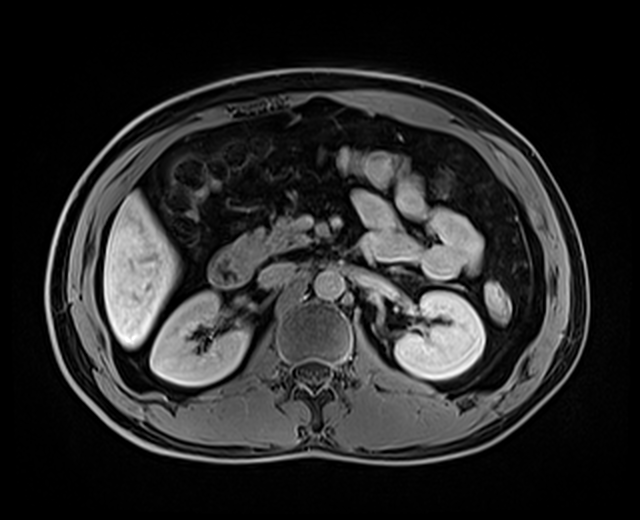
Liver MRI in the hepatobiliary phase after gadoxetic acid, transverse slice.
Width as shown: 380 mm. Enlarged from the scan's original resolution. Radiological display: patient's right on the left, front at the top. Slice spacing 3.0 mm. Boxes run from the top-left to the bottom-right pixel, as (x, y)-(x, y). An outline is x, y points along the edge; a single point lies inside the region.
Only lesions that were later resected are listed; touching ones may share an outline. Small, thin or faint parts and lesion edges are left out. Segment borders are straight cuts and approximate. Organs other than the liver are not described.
On this slice:
- Segment 5: outline (130, 194) (141, 198) (155, 227) (171, 248) (175, 262) (173, 279) (161, 301) (106, 303) (106, 246) (114, 218)
- Segment 6: outline (152, 302) (161, 303) (143, 339) (135, 345) (122, 343) (112, 327) (106, 304)
This slice passes through no resected lesion.